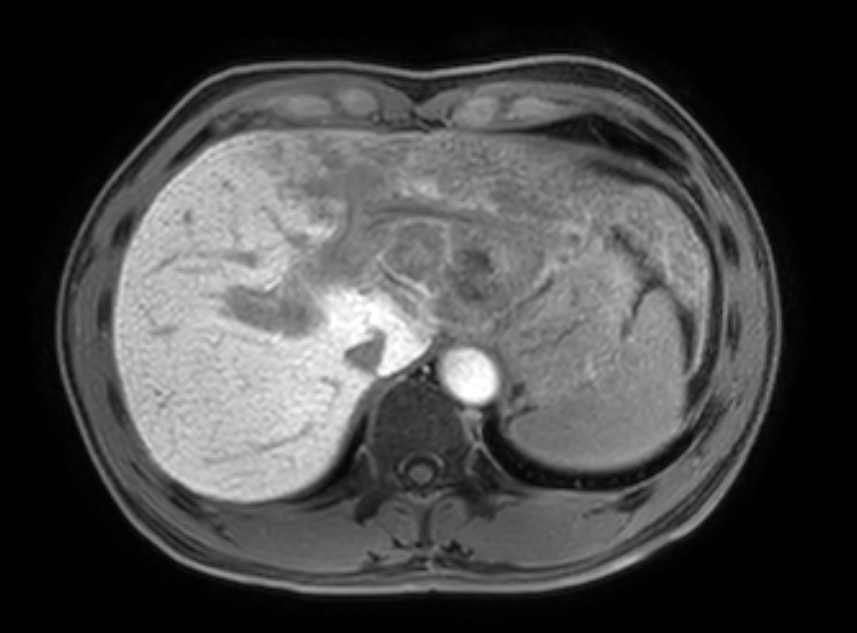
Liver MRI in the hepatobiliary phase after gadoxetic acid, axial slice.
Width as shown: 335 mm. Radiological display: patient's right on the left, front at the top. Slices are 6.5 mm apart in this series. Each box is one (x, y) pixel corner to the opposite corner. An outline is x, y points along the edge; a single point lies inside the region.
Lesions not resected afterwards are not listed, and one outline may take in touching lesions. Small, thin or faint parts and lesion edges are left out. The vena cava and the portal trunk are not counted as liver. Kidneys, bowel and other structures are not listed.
Located structures:
- Liver: outline 269,128 479,135 658,192 705,245 714,275 700,369 681,376 692,323 666,275 611,231 503,319 463,327 433,315 433,339 398,370 380,371 380,337 357,342 348,361 368,382 339,460 313,487 237,500 183,485 159,467 129,411 113,335 123,262 192,159
- Spleen: outline 648,296 670,300 681,335 681,404 670,431 643,454 596,466 570,466 535,454 516,435 516,416 600,389 620,365 640,304
- Liver lesion 1: outline 358,167 370,167 377,171 380,185 376,192 353,198 340,198 330,192 327,181 331,174; 21 mm across on this slice
- Liver lesion 2: outline 416,216 470,219 481,226 532,234 540,247 540,274 507,317 492,324 463,325 434,316 430,304 437,297 407,276 397,276 384,261 389,239 404,219 and outline 501,180 510,180 515,183 519,188 521,198 529,194 534,195 537,199 536,205 523,216 511,215 503,210 492,198 492,189; longest diameter 62 mm here (largest piece)